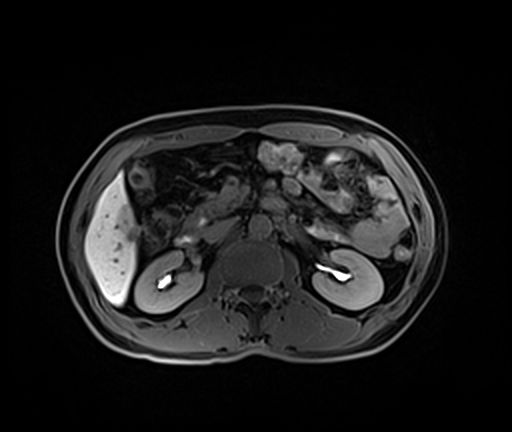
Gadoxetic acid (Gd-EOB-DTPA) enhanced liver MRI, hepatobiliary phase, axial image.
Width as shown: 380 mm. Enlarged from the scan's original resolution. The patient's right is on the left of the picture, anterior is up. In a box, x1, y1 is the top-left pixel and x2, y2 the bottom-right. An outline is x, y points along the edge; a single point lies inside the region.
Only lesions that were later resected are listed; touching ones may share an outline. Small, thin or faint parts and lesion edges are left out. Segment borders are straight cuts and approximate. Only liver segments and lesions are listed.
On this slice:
- Segment V: (113, 226)
- Segment VI: (113, 267)
- Liver lesion: x1=128 y1=226 x2=139 y2=241; located in segment V; longest diameter 12 mm here; hypointense relative to the liver